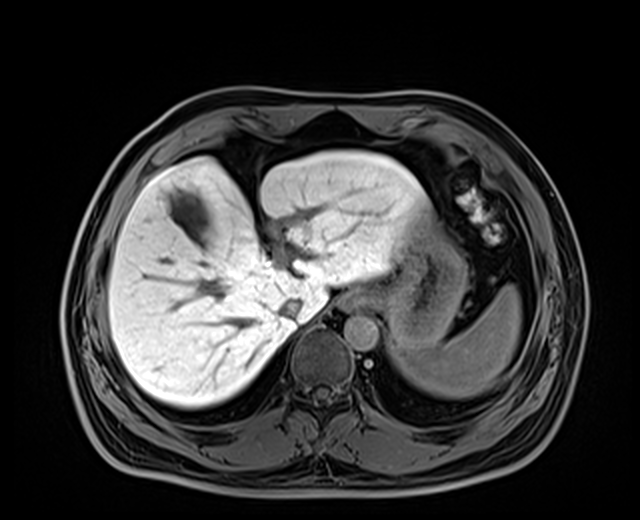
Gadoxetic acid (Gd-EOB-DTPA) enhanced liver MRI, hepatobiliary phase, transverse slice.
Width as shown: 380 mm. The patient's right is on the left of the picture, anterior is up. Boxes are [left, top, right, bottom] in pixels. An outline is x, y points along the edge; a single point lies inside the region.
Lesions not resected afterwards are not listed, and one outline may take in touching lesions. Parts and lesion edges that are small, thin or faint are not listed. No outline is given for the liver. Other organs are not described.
Findings:
- Spleen: outline 506,288 517,296 519,327 503,367 489,381 469,391 438,391 404,369 402,356 423,356 463,340 490,313